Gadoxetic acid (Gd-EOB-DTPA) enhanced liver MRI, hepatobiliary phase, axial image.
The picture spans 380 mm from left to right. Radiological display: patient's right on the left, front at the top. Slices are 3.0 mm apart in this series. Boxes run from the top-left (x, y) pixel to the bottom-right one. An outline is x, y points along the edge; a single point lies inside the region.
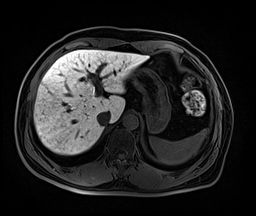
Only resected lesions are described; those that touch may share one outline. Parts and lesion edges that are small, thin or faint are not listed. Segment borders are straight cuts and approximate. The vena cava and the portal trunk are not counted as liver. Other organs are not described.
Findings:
- Liver: (34, 50) to (148, 154)
- Spleen: outline 204,129 206,130 206,135 196,151 187,158 177,162 168,162 157,156 151,148 149,142 150,136 155,136 168,143 180,142 181,140 185,140 196,135 198,133 200,133